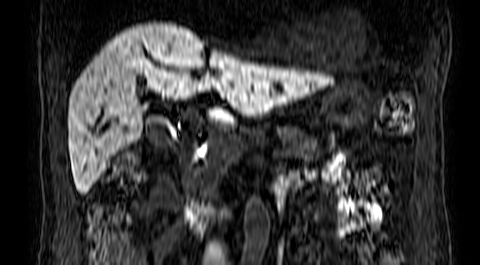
Liver MRI in the hepatobiliary phase after gadoxetic acid, coronal reconstruction from the axial series.
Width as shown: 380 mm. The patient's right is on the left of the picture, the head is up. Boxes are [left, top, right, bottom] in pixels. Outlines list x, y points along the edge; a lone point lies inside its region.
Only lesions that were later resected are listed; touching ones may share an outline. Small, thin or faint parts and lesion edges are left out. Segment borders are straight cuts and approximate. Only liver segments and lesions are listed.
{"segment 1": "outline 216,106 219,106 220,109 226,109 229,111 229,113 233,116 234,123 231,123 230,125 220,125 219,123 216,123 216,121 209,115 210,109 215,109", "segment 2": "outline 212,56 230,56 237,58 238,61 260,63 261,66 317,71 330,76 331,82 323,87 317,87 316,90 215,90 214,87 210,90", "segment 3": "outline 219,91 310,92 301,97 295,97 294,100 283,102 282,105 276,105 275,108 270,108 261,115 242,115 225,97 222,97", "segment 4": "outline 205,71 210,71 209,90 193,90 191,81 193,78 198,78 201,73 204,73 and outline 197,38 199,40 199,42 201,43 203,48 203,55 205,61 205,65 203,67 198,67 197,65 195,65 194,62 193,53 195,52 196,49", "segment 5": "outline 71,96 142,96 137,98 143,103 138,138 108,156 102,171 87,191 78,191 71,166 68,140", "segment 8": "outline 150,20 181,25 196,38 192,55 197,67 190,71 190,75 194,76 190,85 195,92 190,95 165,95 164,92 148,90 145,95 71,95 81,73 110,40 131,25 149,23"}
No resected lesion lies on this slice.